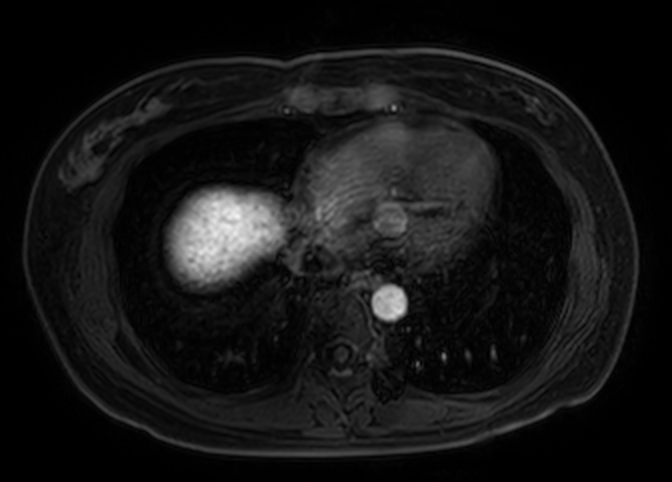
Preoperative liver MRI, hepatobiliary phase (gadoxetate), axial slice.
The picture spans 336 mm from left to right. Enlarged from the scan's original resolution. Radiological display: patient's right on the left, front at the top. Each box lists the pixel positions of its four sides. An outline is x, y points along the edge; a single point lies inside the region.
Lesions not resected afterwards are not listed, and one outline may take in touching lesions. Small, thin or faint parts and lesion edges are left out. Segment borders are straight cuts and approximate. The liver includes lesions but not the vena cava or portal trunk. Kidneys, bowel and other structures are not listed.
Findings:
- Liver: left=170, top=190, right=279, bottom=283